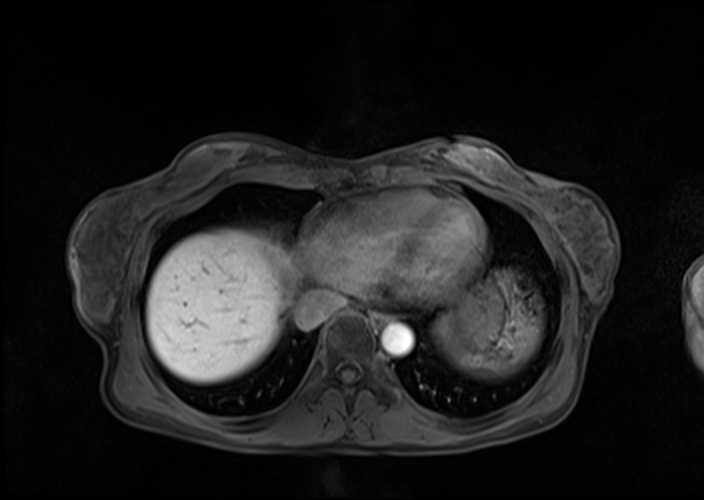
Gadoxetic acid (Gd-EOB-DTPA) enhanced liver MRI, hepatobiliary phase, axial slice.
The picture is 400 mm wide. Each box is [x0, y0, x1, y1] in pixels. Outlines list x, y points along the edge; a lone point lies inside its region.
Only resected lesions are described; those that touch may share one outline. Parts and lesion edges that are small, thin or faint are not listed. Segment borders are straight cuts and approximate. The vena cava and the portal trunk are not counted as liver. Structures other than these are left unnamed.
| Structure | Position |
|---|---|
| liver | outline 206,234 241,236 267,256 279,294 275,310 279,339 255,363 227,379 190,381 166,367 152,345 148,333 148,290 158,273 158,266 170,252 186,240 |